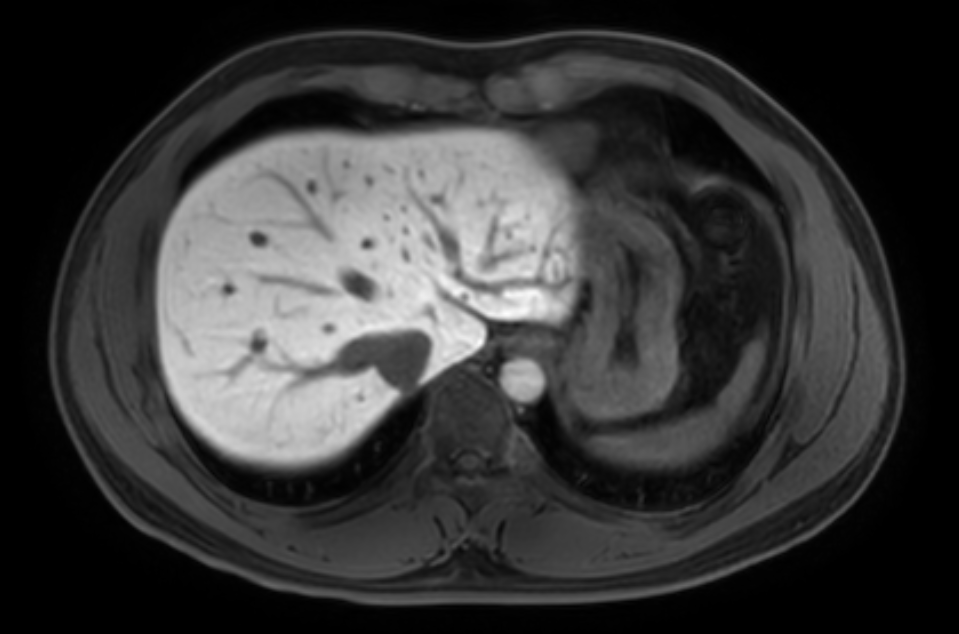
Liver MRI in the hepatobiliary phase after gadoxetic acid, axial slice.
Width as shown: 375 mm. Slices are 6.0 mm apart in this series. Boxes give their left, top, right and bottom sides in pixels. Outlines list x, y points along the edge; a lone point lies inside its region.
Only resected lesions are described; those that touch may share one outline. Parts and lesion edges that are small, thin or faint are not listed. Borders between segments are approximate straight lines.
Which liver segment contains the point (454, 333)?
Segment I.
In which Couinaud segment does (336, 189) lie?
Segment IV.
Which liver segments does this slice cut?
Segments I, II, IV, VII and VIII.
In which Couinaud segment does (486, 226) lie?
Segment II.